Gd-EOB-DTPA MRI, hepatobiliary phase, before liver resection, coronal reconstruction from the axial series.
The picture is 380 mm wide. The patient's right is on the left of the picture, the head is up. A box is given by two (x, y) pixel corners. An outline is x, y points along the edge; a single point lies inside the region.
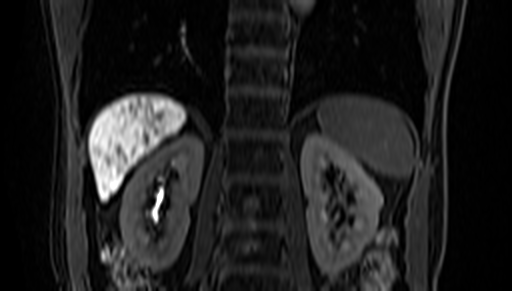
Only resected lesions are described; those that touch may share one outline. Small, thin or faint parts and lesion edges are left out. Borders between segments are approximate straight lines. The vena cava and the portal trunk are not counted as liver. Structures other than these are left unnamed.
The liver is seen at outline (121, 97) (168, 97) (181, 106) (185, 120) (181, 122) (177, 132) (171, 132) (169, 136) (159, 140) (148, 153) (138, 157) (135, 164) (125, 170) (117, 188) (108, 197) (101, 197) (94, 166) (90, 160) (90, 134) (98, 114). The spleen is seen at outline (333, 97) (368, 97) (371, 101) (382, 101) (385, 105) (392, 105) (399, 110) (413, 146) (409, 172) (404, 177) (375, 169) (369, 161) (363, 161) (353, 149) (343, 149) (334, 136) (322, 132) (316, 114) (322, 102) (330, 101).